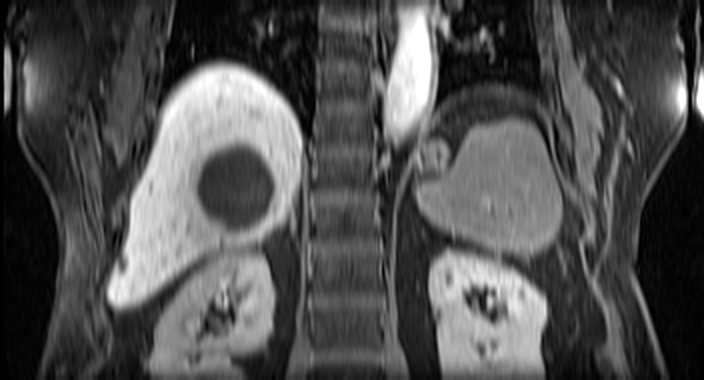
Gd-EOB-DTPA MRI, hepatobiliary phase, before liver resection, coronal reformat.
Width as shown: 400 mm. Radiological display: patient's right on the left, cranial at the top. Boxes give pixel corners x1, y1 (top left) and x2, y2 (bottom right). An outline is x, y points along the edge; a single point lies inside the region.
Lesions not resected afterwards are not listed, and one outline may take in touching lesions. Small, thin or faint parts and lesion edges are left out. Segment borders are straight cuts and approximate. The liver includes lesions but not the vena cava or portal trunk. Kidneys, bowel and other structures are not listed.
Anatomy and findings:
- Liver: x1=108 y1=63 x2=301 y2=310
- Spleen: x1=416 y1=121 x2=557 y2=252
No lesion that was later resected is cut by this slice.